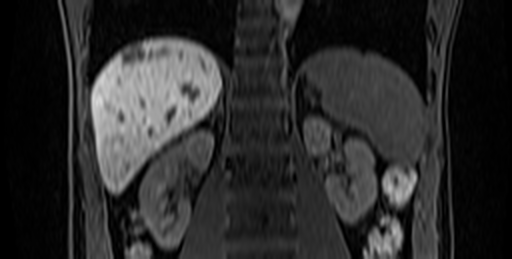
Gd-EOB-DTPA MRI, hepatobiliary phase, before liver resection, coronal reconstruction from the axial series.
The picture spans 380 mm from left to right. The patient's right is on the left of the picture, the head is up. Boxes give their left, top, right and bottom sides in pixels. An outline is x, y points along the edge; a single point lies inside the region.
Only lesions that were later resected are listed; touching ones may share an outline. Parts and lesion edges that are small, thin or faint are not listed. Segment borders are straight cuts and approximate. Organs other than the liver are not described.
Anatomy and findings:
- S6: outline (93, 93) (217, 95) (211, 108) (199, 120) (195, 120) (187, 128) (181, 128) (158, 149) (154, 149) (123, 189) (119, 193) (112, 193) (100, 172) (92, 116)
- S7: outline (153, 36) (178, 36) (180, 40) (192, 40) (195, 45) (207, 49) (215, 57) (219, 69) (221, 87) (217, 92) (94, 92) (102, 69) (112, 57) (118, 55) (124, 45) (130, 45) (133, 40) (151, 40)
- Liver lesion: outline (133, 40) (143, 41) (141, 47) (145, 49) (143, 55) (147, 57) (147, 59) (136, 60) (134, 64) (123, 64) (120, 49) (122, 49) (124, 45) (130, 45); located in S7; longest diameter 23 mm here; darker than the surrounding parenchyma